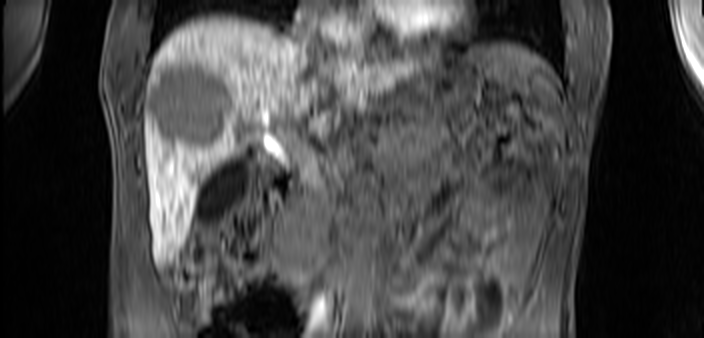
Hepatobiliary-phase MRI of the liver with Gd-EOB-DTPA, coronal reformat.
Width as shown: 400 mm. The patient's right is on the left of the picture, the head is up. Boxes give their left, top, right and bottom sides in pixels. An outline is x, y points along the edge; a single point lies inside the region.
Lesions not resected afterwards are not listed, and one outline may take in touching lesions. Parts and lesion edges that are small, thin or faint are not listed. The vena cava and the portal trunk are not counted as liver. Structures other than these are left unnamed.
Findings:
- Liver: outline (199, 16) (262, 21) (303, 54) (307, 74) (324, 74) (335, 63) (419, 67) (408, 78) (365, 94) (364, 110) (343, 105) (335, 125) (322, 136) (309, 131) (310, 117) (296, 110) (259, 120) (248, 136) (237, 136) (233, 151) (199, 180) (189, 236) (170, 263) (155, 263) (144, 120) (148, 85) (160, 48) (179, 26)
- Spleen: outline (533, 79) (544, 79) (545, 83) (547, 85) (551, 85) (551, 88) (553, 90) (557, 91) (557, 93) (553, 96) (553, 104) (552, 105) (541, 105) (540, 104) (538, 96) (534, 93) (532, 88) (532, 80)
- Lesion: outline (189, 53) (200, 53) (205, 63) (229, 80) (233, 104) (223, 117) (225, 135) (212, 147) (159, 142) (162, 133) (146, 109) (158, 64) (178, 63); measuring 56 mm on this slice; hypointense relative to the liver